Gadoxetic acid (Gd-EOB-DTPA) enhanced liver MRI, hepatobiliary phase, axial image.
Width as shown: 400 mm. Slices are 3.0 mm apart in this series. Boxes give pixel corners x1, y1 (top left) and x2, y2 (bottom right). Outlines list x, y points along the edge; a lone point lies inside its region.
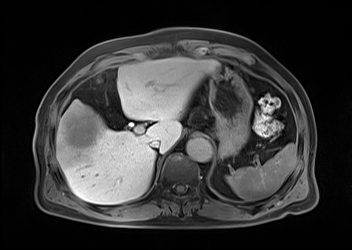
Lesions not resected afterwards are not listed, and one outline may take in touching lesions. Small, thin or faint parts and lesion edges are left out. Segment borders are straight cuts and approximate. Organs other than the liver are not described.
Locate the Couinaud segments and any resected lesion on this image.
Segment I (caudate lobe) occupies outline 166,120 176,120 181,125 181,132 176,141 162,153 160,152 160,142 157,139 149,140 144,134 153,124. Segment III (left lateral section, inferior) lies at outline 180,56 198,60 214,59 218,61 218,65 194,86 179,118 157,121 153,119 136,120 127,117 122,110 117,86 118,68 121,65. Segment V (right anterior section, inferior): outline 75,99 79,99 81,102 96,113 107,128 115,131 129,131 136,136 143,135 149,141 148,145 150,149 70,174 64,174 56,157 56,131 62,116 65,113 65,110. Segment VI (right posterior section, inferior) occupies outline 151,149 155,151 156,154 147,189 144,193 131,201 116,204 100,204 85,201 71,191 69,184 66,181 65,176 67,175 137,155. The liver lesion occupies outline 79,106 89,110 99,121 99,132 95,139 95,145 89,147 85,151 71,149 63,142 59,133 63,116 71,109, located in segment V, longest diameter 53 mm here, hypointense relative to the liver.